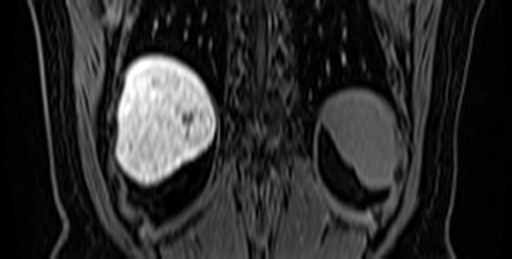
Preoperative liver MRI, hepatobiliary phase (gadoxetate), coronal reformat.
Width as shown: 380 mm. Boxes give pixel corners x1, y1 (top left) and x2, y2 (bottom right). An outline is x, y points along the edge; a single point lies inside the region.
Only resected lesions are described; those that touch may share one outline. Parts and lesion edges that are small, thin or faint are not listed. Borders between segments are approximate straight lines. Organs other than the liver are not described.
S6: (158, 129). S7 lies at (151, 72).
No lesion that was later resected is cut by this slice.